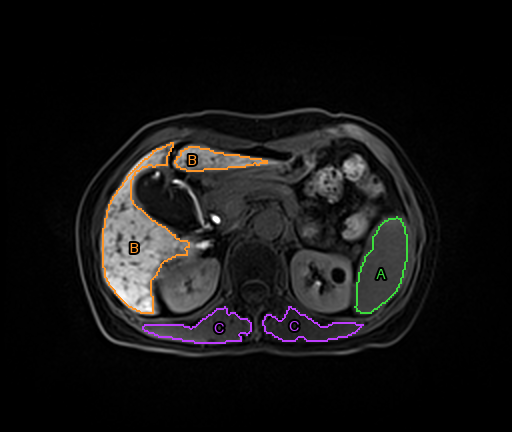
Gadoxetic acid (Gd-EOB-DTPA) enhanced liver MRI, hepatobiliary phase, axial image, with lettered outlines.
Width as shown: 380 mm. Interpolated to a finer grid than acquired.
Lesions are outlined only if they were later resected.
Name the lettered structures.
A: spleen
B: liver
C: paraspinal musculature